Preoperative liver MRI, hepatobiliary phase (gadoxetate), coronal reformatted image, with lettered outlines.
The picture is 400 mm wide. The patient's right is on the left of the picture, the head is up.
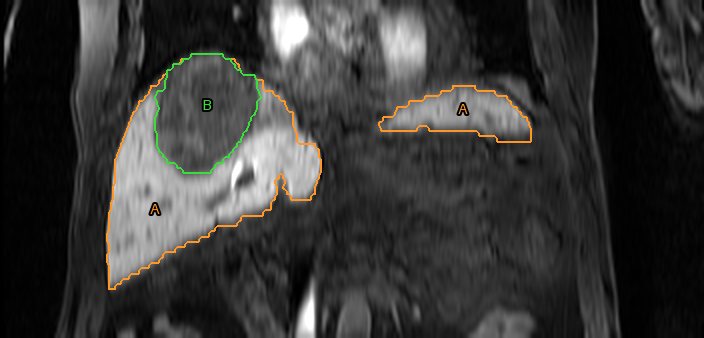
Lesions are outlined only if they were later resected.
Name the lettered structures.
A: liver
B: lesion (later resected)